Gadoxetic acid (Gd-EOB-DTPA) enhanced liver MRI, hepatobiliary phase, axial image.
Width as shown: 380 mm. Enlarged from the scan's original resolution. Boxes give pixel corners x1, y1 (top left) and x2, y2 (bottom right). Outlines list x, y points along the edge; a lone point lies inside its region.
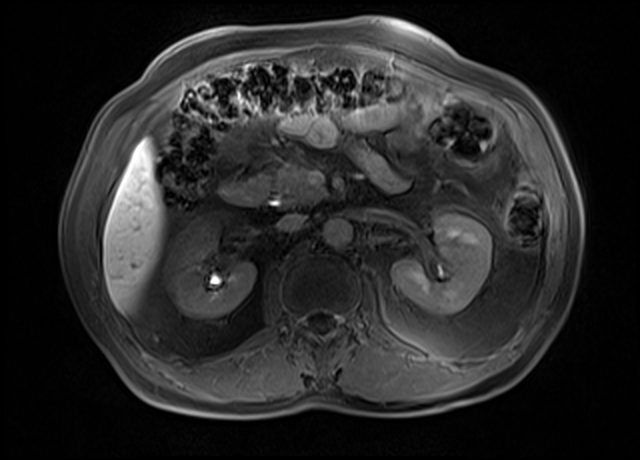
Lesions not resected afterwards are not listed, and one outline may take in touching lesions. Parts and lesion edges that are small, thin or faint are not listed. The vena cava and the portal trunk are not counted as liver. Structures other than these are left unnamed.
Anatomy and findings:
- Liver: x1=104 y1=140 x2=161 y2=311
- Right paraspinal muscle group (erector spinae): x1=186 y1=346 x2=311 y2=401
- Left paraspinal muscle group (erector spinae): x1=328 y1=344 x2=457 y2=399
No lesion that was later resected is cut by this slice.